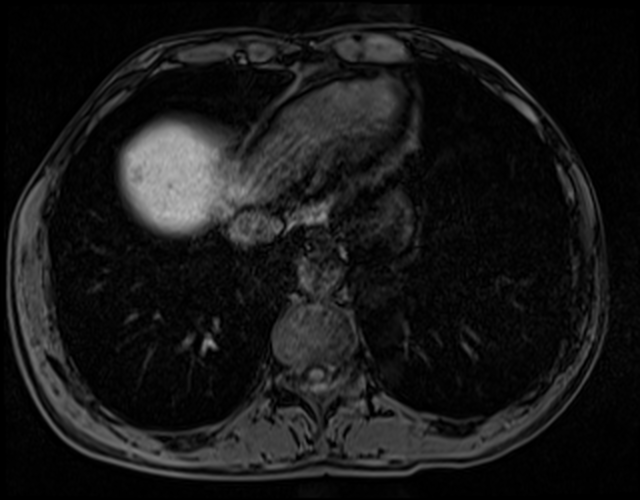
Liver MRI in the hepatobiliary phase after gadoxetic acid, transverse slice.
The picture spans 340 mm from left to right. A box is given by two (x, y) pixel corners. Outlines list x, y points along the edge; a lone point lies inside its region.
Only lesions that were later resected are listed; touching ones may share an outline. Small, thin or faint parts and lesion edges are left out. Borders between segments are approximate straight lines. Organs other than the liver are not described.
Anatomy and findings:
- Segment 4: outline (164, 122) (183, 124) (215, 144) (233, 186) (233, 195) (225, 207) (210, 207) (155, 167) (128, 153) (130, 144) (142, 132)
- Segment 8: outline (126, 152) (213, 208) (213, 215) (189, 231) (166, 231) (146, 221) (130, 203) (124, 187) (122, 160)